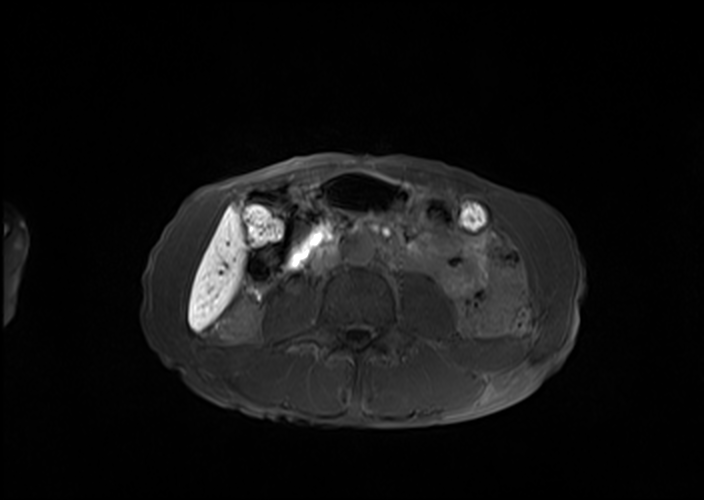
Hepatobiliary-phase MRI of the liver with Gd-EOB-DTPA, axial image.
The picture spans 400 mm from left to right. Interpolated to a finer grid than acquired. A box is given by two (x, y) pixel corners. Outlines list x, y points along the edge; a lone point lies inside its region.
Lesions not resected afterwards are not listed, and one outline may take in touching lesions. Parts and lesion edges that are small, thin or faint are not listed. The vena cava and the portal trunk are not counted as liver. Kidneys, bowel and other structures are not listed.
{"liver": "outline (228, 206) (237, 212) (237, 227) (245, 248) (241, 271) (227, 305) (205, 327) (194, 329) (188, 319) (188, 308) (196, 272)", "right paraspinal musculature": "(288, 382)", "left paraspinal musculature": "(426, 383)"}